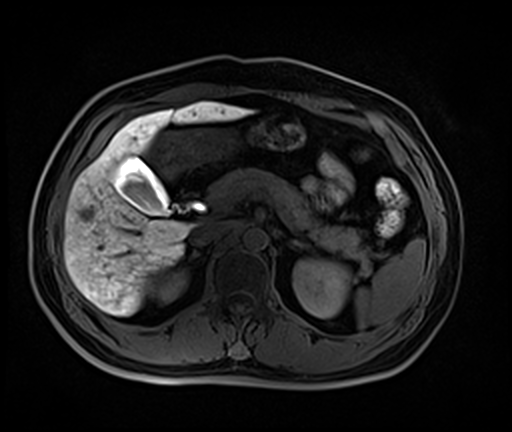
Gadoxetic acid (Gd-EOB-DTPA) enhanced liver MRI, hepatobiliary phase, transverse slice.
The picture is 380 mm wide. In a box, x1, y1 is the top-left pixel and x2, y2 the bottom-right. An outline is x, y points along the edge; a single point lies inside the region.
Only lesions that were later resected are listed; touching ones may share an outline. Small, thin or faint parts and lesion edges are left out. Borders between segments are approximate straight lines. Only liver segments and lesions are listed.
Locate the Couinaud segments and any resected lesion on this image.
Couinaud segment III lies at (201, 111). Couinaud segment IV is seen at (135, 136). Couinaud segment V lies at (95, 216). Couinaud segment VI is seen at (112, 277). Hepatic lesion: x1=80 y1=208 x2=95 y2=223, lying in Couinaud segment V, longest diameter 12 mm here, hypointense relative to the liver.